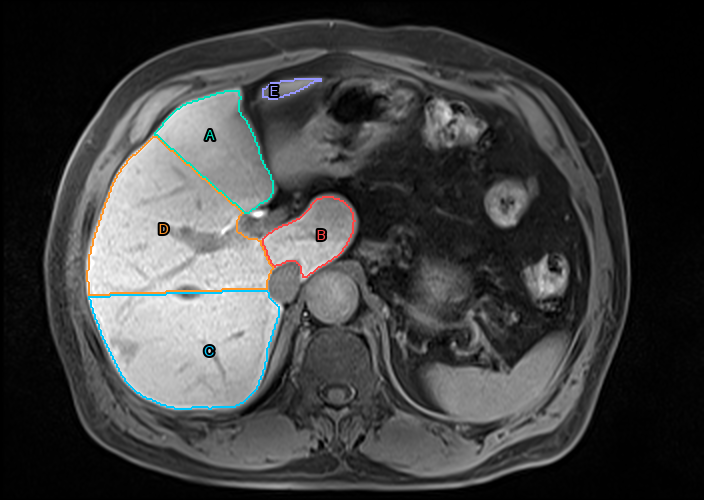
Gadoxetic acid (Gd-EOB-DTPA) enhanced liver MRI, hepatobiliary phase, axial image, with regions outlined and lettered.
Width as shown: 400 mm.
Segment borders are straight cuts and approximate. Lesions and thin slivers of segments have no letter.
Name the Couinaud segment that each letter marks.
A: segment IV
B: segment I
C: segment VI
D: segment V
E: segment III